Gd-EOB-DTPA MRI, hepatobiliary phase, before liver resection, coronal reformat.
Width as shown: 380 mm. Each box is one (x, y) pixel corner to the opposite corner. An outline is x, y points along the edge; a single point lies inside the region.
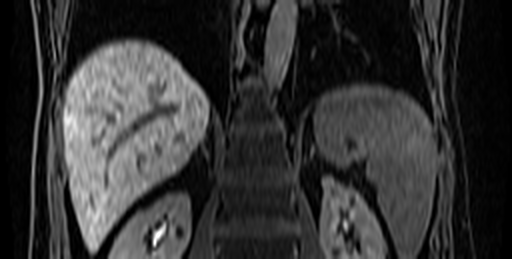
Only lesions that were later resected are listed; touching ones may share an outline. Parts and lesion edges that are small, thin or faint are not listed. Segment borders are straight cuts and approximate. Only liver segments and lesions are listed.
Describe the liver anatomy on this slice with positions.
Segment V occupies outline 64,121 137,122 135,128 130,133 118,137 109,150 109,164 103,179 101,197 89,225 83,231 95,243 96,250 88,249 72,201 70,171 64,144. Segment VI lies at outline 139,121 204,121 205,128 181,168 151,185 139,197 135,197 121,211 97,246 84,231 90,225 102,197 104,179 110,164 110,150 114,142 124,134 130,134. Segment VII: outline 139,40 169,53 199,86 209,106 206,121 140,120 144,112 144,90 138,55. Segment VIII lies at outline 113,40 137,41 143,90 143,112 139,120 64,120 66,94 76,69 98,49 110,45.
No lesion that was later resected is cut by this slice.